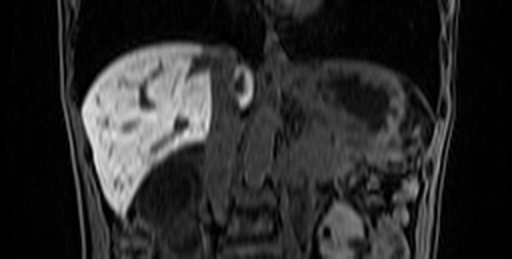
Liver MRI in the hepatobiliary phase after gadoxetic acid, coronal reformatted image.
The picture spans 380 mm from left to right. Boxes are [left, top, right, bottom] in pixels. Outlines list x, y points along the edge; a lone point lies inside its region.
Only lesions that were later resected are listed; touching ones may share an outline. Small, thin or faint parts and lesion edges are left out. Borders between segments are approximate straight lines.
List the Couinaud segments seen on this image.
Segments 1, 5 and 8.
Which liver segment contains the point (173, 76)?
Segment 8.
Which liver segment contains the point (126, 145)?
Segment 5.
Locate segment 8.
Outline 157,40 198,40 211,49 215,59 209,74 209,112 84,112 86,98 96,78 110,61 138,45 154,45.